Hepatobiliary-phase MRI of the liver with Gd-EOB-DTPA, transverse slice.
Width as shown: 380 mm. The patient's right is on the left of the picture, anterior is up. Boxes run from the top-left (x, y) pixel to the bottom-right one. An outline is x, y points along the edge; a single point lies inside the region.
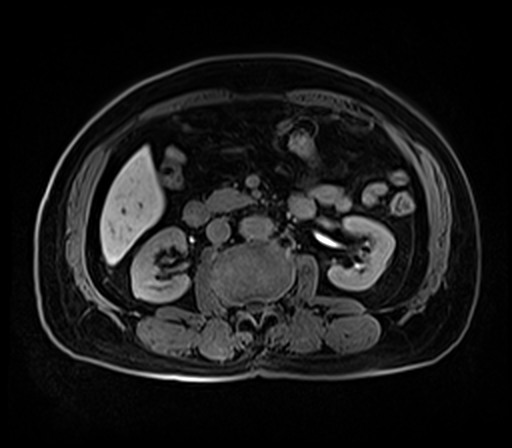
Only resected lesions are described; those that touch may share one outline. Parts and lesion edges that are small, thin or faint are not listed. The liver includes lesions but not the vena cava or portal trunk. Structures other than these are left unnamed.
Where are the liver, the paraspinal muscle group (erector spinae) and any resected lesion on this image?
Liver: (100, 148) to (163, 263). Right paraspinal muscle group (erector spinae): (134, 318) to (251, 359). The left paraspinal muscle group (erector spinae) lies at (268, 310) to (379, 355).
No resected lesion lies on this slice.